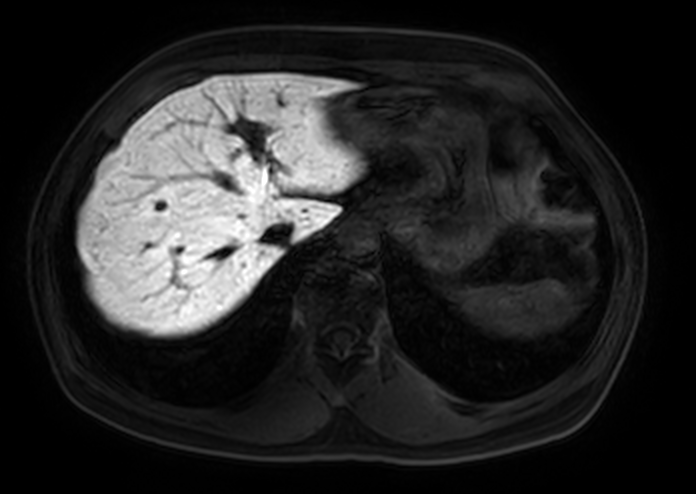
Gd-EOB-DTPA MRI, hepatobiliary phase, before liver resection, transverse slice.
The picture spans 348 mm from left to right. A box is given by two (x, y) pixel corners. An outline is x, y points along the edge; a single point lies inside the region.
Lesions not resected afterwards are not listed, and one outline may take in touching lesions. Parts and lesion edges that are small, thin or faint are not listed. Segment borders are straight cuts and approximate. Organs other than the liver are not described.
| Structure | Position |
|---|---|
| segment I | outline (288, 198) (309, 198) (337, 204) (345, 213) (290, 247) (290, 238) (296, 226) (280, 223) (280, 206) |
| segment II | outline (256, 72) (295, 72) (359, 86) (338, 89) (325, 104) (339, 143) (349, 144) (359, 160) (347, 187) (297, 199) (276, 191) (262, 159) (274, 130) (257, 121) (242, 123) (228, 81) |
| segment IV | outline (218, 76) (227, 76) (241, 120) (241, 125) (224, 125) (219, 129) (239, 136) (252, 160) (263, 160) (275, 191) (287, 198) (279, 206) (279, 217) (166, 101) (176, 92) |
| segment VII | outline (252, 242) (267, 242) (283, 248) (285, 253) (273, 269) (255, 282) (247, 299) (191, 333) (160, 337) (122, 329) (98, 309) (92, 297) |
| segment VIII | outline (164, 100) (279, 218) (279, 225) (270, 227) (259, 241) (90, 295) (86, 285) (88, 268) (76, 247) (82, 204) (94, 193) (100, 160) (126, 139) (128, 130) (146, 110) |
No resected lesion lies on this slice.